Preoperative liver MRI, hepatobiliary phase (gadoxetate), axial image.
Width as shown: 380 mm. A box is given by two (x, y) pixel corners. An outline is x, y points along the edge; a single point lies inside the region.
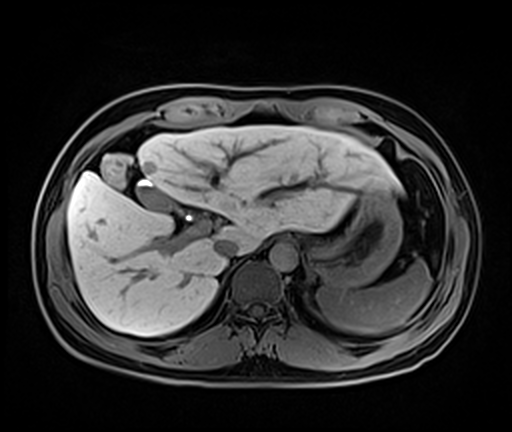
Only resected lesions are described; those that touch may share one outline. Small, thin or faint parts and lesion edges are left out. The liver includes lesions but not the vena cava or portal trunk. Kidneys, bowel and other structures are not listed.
{"liver": "box (68, 122)-(411, 335)", "spleen": "outline (416, 260) (421, 260) (427, 268) (429, 287) (421, 303) (399, 325) (361, 333) (342, 329) (328, 319) (326, 312) (316, 301) (316, 292) (320, 288) (329, 288) (346, 294) (387, 288) (388, 284) (401, 278)", "liver lesion": "outline (148, 160) (151, 160) (152, 162) (155, 162) (155, 165) (157, 166) (157, 169) (155, 170) (155, 173) (152, 173) (151, 175) (148, 175) (147, 173) (144, 173) (144, 170) (142, 169) (142, 166) (144, 165) (144, 162) (147, 162); longest diameter 12 mm here"}